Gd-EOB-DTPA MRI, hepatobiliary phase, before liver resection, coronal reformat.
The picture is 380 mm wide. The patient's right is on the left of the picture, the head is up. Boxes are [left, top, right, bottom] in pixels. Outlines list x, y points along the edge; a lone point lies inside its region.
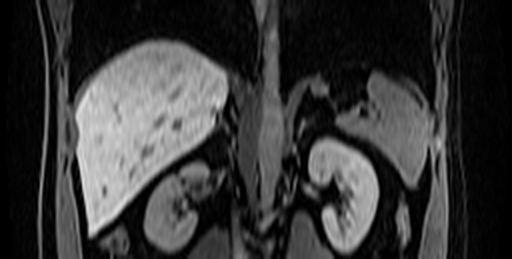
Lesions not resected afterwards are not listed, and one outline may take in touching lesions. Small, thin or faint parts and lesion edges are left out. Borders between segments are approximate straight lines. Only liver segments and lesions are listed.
Segment VI: [76, 113, 213, 234]. Segment VII is seen at [78, 40, 225, 113].